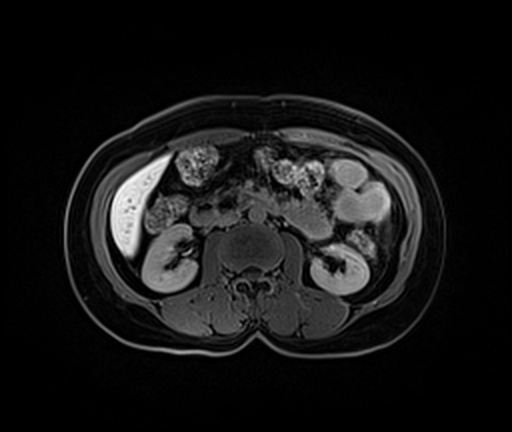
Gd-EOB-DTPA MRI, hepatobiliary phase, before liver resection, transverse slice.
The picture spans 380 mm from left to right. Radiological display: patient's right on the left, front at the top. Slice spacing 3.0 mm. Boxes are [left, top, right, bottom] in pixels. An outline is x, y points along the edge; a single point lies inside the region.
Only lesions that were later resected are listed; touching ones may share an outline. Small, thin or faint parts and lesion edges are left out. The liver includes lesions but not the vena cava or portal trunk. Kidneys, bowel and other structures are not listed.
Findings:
- Liver: outline 160,158 167,158 167,163 139,210 135,251 131,255 126,255 122,253 112,235 110,216 114,198 128,178
- Right paraspinal muscle group (erector spinae): outline 210,292 227,292 234,300 238,296 249,300 249,313 241,320 239,333 220,331 213,323 207,326 211,330 209,333 188,331 170,323 164,315 168,300
- Left paraspinal muscle group (erector spinae): outline 286,292 303,296 318,304 343,304 349,308 349,313 335,331 327,335 310,337 306,335 301,323 298,323 289,335 280,335 272,331 270,324 264,319 262,298 279,298